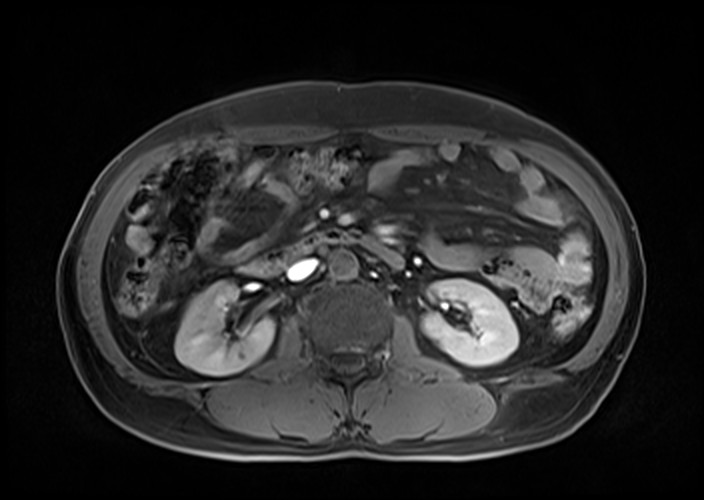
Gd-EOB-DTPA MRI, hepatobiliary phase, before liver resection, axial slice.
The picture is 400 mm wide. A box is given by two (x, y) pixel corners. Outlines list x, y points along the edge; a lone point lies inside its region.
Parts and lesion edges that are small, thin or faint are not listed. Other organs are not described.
The right paraspinal muscle group lies at (212, 378)-(345, 441). Left paraspinal muscle group: (358, 372)-(495, 441).